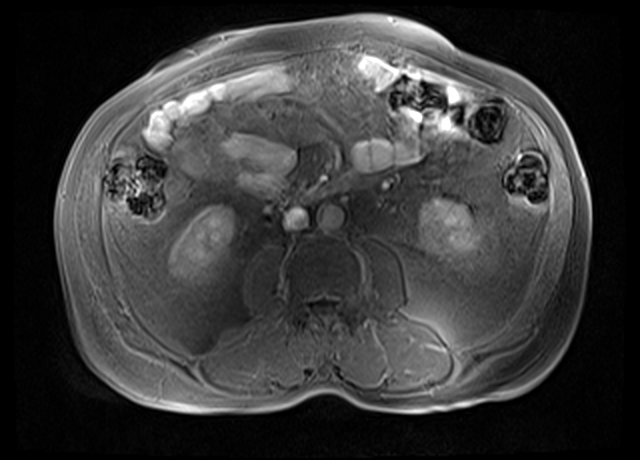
Gadoxetic acid (Gd-EOB-DTPA) enhanced liver MRI, hepatobiliary phase, axial image.
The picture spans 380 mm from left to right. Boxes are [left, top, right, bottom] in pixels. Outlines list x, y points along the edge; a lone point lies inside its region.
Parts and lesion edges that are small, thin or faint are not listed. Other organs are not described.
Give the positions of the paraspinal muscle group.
The right paraspinal muscle group is seen at [196, 330, 313, 397]. The left paraspinal muscle group lies at [334, 328, 449, 391].